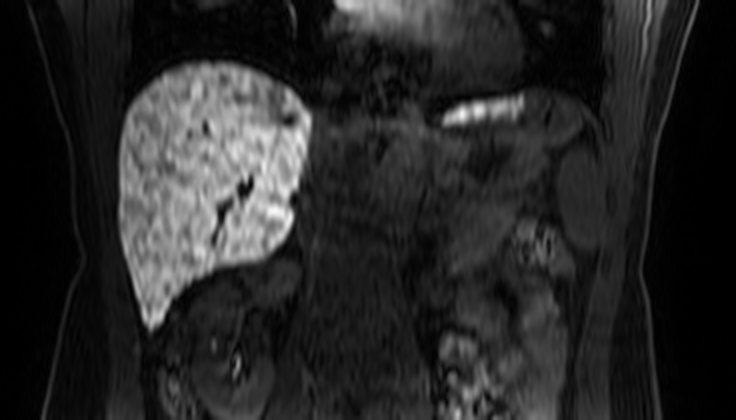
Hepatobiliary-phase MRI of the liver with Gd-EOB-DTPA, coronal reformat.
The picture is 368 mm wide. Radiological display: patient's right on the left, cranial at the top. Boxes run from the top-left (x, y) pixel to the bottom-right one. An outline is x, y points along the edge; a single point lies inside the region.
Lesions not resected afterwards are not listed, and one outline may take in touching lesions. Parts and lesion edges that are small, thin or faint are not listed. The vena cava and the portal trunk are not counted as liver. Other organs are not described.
Liver: outline 191,60 232,60 272,76 277,84 286,84 303,105 311,137 309,154 289,197 291,222 277,246 258,259 225,263 187,279 163,313 163,322 151,331 142,318 142,305 134,294 118,238 122,125 130,105 146,90 145,84 152,84 161,72 and outline 527,92 564,92 580,100 589,109 581,117 585,130 571,135 570,143 533,143 534,129 518,111 512,115 477,115 454,123 440,118 467,100 494,100 497,96 524,96. The spleen lies at outline 573,148 587,149 585,154 595,161 603,185 605,222 597,237 599,242 590,251 574,242 562,218 560,177 562,165. The liver lesion occupies outline 527,92 564,92 580,100 589,109 581,117 585,130 571,135 570,143 533,143 534,129 520,114 526,110, measuring 35 mm on this slice, hypointense relative to the liver.